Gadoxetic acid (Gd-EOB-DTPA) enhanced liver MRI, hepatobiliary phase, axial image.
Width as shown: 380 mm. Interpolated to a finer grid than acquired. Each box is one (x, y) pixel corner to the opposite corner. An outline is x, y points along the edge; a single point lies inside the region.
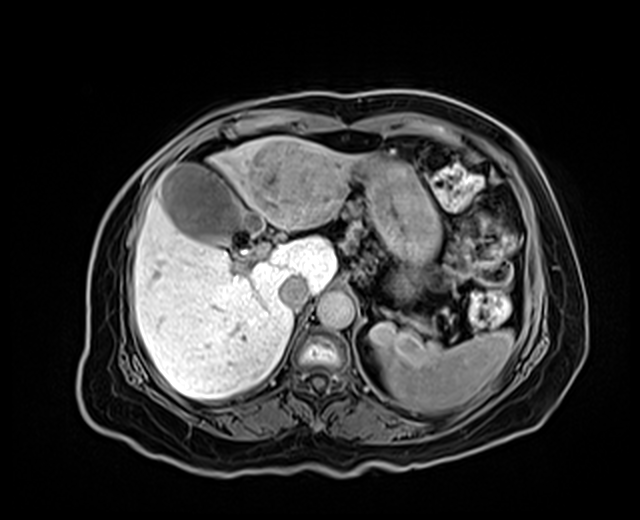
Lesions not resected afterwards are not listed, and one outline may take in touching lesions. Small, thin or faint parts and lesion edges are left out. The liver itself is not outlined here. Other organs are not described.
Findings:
- Spleen: outline 492,334 509,334 511,347 481,387 465,399 445,405 414,405 398,399 384,383 382,354 389,354 404,366 410,362 427,364 478,336
- Hepatic lesion: outline 278,138 307,140 338,156 363,158 351,168 349,193 341,202 339,215 325,225 307,229 280,227 272,223 250,197 250,160 260,148; 71 mm across on this slice